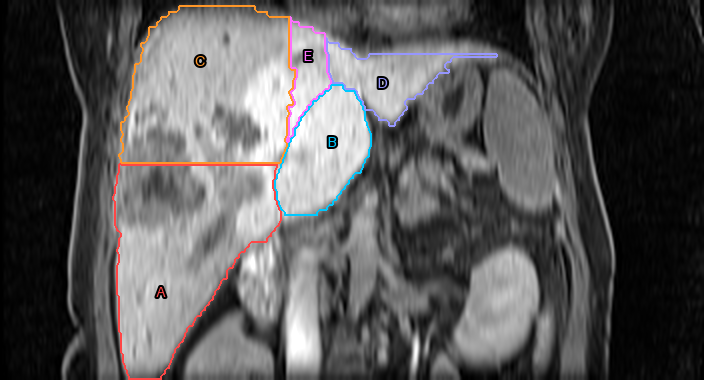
Preoperative liver MRI, hepatobiliary phase (gadoxetate), coronal reformatted image, with regions outlined and lettered.
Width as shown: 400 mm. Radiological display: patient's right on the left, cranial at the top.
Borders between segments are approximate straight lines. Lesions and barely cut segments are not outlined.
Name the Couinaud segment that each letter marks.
A: segment V
B: segment I
C: segment VIII
D: segment II
E: segment IV